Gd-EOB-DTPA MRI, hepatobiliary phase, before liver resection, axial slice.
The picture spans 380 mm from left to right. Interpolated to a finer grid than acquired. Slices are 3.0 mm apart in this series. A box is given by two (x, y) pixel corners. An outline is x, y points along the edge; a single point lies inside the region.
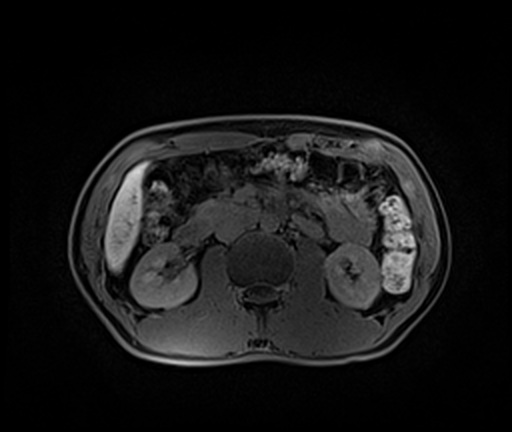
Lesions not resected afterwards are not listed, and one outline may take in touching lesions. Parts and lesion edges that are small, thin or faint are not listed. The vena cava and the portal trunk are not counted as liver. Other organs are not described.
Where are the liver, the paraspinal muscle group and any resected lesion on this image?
The liver is seen at outline (140, 164) (143, 164) (143, 173) (139, 184) (141, 213) (137, 231) (133, 245) (121, 267) (112, 269) (106, 257) (106, 232) (110, 212) (126, 176). The right paraspinal muscle group lies at outline (212, 304) (225, 304) (234, 314) (243, 312) (257, 322) (255, 339) (245, 344) (247, 349) (243, 355) (208, 355) (160, 349) (146, 343) (140, 335) (138, 326) (142, 316) (195, 316). The left paraspinal muscle group is seen at outline (294, 300) (308, 308) (323, 312) (326, 316) (377, 318) (381, 325) (367, 343) (353, 349) (286, 353) (272, 343) (266, 326) (274, 316) (287, 316) (286, 312) (292, 307).
No lesion that was later resected is cut by this slice.